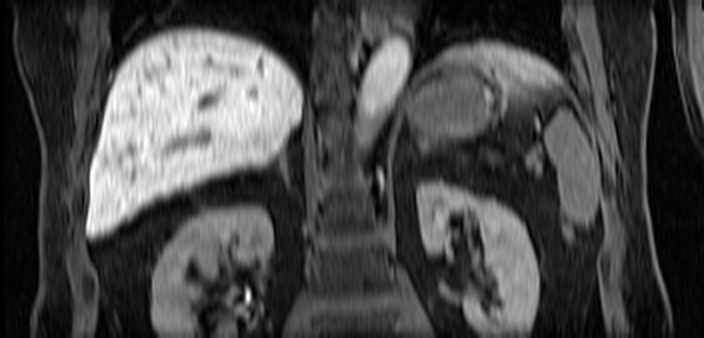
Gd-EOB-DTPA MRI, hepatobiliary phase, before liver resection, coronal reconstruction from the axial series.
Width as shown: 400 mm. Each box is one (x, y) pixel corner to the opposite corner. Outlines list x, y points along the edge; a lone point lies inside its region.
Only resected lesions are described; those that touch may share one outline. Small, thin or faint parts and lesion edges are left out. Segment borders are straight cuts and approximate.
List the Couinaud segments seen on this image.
S5, S6, S7 and S8.
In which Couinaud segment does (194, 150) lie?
S6.
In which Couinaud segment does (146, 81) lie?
S8.